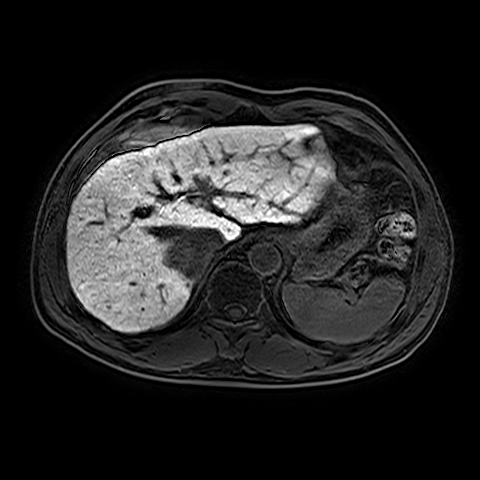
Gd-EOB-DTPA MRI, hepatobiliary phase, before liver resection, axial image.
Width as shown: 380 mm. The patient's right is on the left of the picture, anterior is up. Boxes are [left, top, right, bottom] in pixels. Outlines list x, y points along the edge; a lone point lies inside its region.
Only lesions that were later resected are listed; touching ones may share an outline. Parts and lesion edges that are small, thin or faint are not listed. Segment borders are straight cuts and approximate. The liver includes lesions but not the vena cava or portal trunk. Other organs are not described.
Liver: [67, 125, 328, 331]. The spleen occupies [283, 279, 402, 341]. The focal liver lesion occupies [163, 236, 211, 278], lying in segment VII, longest diameter 40 mm here, hypointense to the surrounding liver.